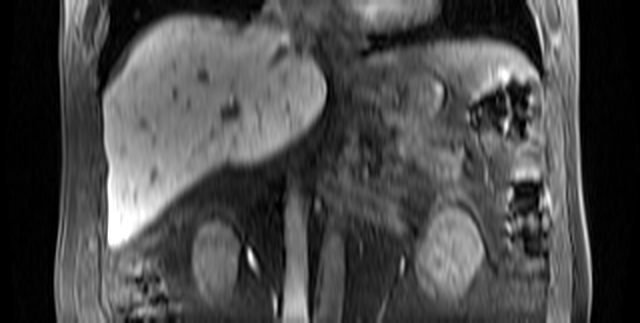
Liver MRI in the hepatobiliary phase after gadoxetic acid, coronal reconstruction from the axial series.
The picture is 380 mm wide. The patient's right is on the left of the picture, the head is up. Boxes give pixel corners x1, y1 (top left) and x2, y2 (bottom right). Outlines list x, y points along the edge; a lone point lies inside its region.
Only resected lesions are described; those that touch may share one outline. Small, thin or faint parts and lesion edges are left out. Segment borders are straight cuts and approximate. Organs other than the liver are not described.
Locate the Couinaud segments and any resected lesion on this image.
Couinaud segment I lies at outline 300,56 309,56 319,66 325,82 325,99 311,124 298,135 289,135 284,140 270,109 270,101 290,61 298,61. Couinaud segment V lies at outline 104,101 225,101 219,112 223,121 240,119 240,101 269,101 283,140 259,160 225,160 222,166 214,166 167,201 150,221 131,233 128,241 114,241. Couinaud segment VIII lies at outline 183,10 187,15 214,15 217,20 234,20 237,25 270,25 279,31 281,79 270,100 104,100 108,87 122,74 134,46 146,31 167,15 180,15.
No resected lesion lies on this slice.